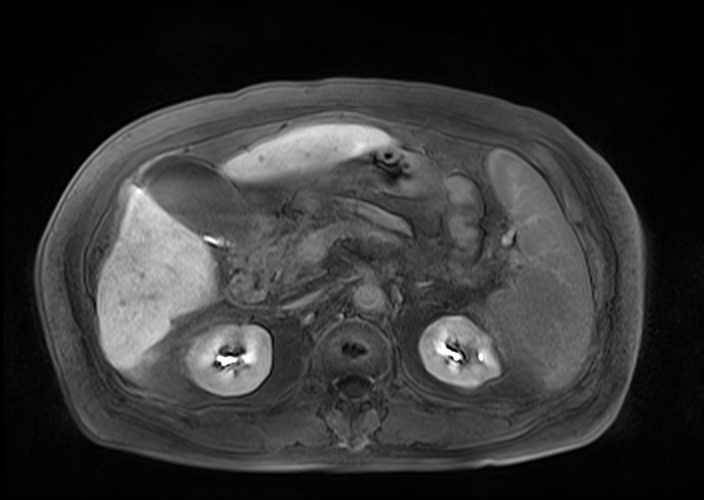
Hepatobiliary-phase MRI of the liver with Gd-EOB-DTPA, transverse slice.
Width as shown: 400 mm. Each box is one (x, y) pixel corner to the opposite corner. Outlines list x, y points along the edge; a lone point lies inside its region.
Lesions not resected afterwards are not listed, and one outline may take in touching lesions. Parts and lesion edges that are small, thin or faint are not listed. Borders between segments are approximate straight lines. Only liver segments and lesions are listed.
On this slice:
- Segment III: outline 314,124 373,126 385,132 389,141 349,159 263,181 234,179 224,171 224,166 234,156 300,126
- Segment V: outline 134,188 145,190 174,222 191,230 207,246 213,258 211,295 184,291 161,281 104,267 116,245 124,208
- Segment VI: outline 102,268 209,296 211,301 205,307 174,317 169,331 145,352 137,367 116,371 102,355 96,329 96,296
No lesion that was later resected is cut by this slice.